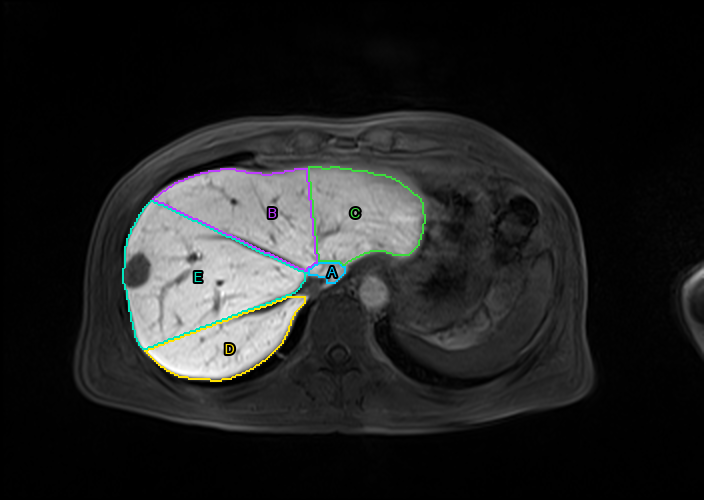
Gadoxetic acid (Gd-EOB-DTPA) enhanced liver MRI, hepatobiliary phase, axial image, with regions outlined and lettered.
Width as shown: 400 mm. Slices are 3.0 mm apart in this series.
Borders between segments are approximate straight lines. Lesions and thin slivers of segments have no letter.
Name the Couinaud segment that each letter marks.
A: S1
B: S4
C: S2
D: S7
E: S8